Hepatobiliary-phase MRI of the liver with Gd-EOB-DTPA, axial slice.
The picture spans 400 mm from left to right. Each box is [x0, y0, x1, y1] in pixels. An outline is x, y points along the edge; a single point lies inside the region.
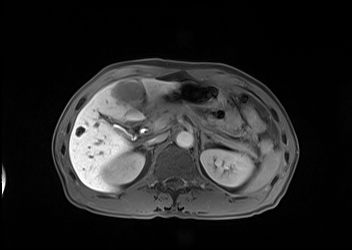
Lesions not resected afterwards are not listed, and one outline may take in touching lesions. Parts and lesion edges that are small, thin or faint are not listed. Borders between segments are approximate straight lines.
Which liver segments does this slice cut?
S3, S4, S5 and S6.
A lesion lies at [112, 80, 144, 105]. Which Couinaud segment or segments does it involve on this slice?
S4.
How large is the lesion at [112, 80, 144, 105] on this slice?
About 38 mm.
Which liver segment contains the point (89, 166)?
S6.